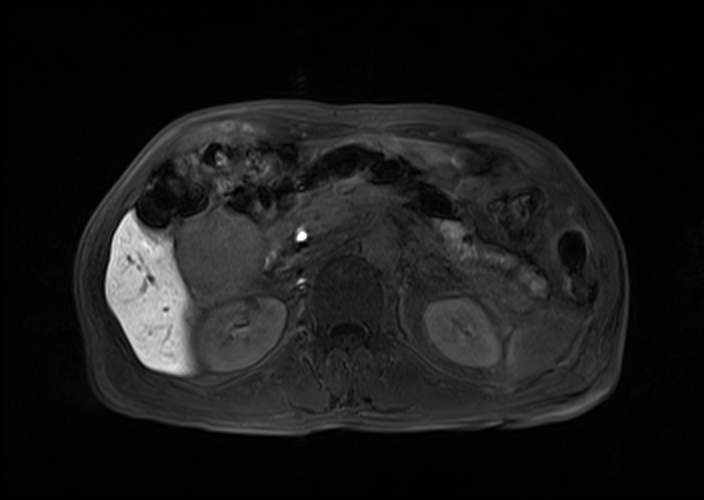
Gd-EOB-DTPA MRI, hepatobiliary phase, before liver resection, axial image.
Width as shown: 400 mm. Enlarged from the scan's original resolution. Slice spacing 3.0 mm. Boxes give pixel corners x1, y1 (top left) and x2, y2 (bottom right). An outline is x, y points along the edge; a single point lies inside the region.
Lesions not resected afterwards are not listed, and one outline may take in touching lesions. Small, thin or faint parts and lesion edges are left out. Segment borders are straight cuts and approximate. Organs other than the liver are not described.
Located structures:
- Segment 5: outline 214,210 235,212 259,226 265,257 257,283 106,281 114,234 128,212 135,214 142,228 169,242 177,258 186,226
- Segment 6: outline 106,282 251,284 251,287 215,299 193,298 193,309 187,322 189,371 170,373 154,369 138,357 122,322 108,303
- Focal liver lesion: outline 214,210 225,210 255,222 261,230 265,248 257,283 231,295 204,295 196,291 186,281 178,261 178,246 186,226; lying in segment 5, extending into segment 6; 52 mm across on this slice; hypointense relative to the liver